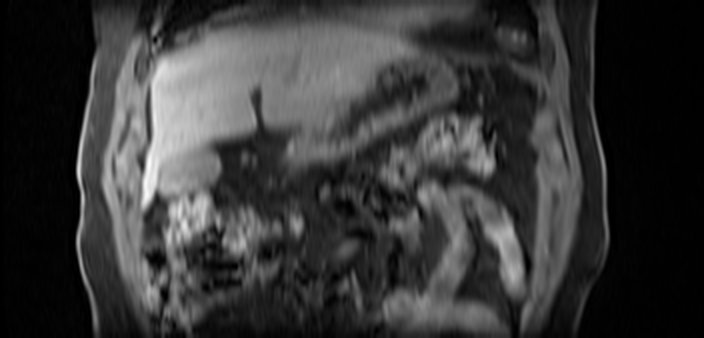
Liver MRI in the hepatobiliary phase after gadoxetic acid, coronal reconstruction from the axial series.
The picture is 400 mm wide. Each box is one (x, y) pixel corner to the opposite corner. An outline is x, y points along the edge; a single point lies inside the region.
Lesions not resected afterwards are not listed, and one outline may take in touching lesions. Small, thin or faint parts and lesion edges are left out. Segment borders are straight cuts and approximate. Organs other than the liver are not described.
Anatomy and findings:
- Segment 2: outline 277,21 292,21 294,26 368,26 371,32 398,32 407,42 414,42 417,51 414,57 397,57 394,62 383,62 367,83 277,84
- Segment 3: outline 271,84 361,85 361,88 356,94 335,99 322,115 301,120 298,126 267,126 262,114 262,90 268,90
- Segment 4: outline 219,21 242,21 244,26 249,21 275,22 275,83 253,91 252,131 242,136 217,136 214,142 184,152 180,136 154,131 154,75 167,53 176,53 183,42 200,42 218,32
- Segment 5: outline 154,132 166,132 169,137 180,137 183,143 183,152 179,152 177,157 165,157 163,159 157,170 157,183 153,186 153,194 149,204 143,210 146,159 154,141